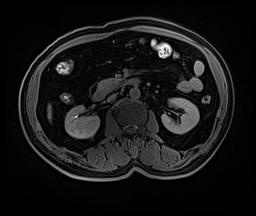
Gd-EOB-DTPA MRI, hepatobiliary phase, before liver resection, axial slice.
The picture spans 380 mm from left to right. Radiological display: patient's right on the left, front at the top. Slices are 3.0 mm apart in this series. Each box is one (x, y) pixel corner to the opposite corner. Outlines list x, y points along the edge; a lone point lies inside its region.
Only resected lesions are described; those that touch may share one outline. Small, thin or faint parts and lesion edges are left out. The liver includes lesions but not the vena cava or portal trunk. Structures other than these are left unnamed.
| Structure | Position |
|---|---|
| liver | (48, 105) to (51, 120) |
| right paraspinal muscle group (erector spinae) | (88, 142) to (130, 169) |
| left paraspinal muscle group (erector spinae) | (137, 140) to (179, 168) |
No resected lesion lies on this slice.